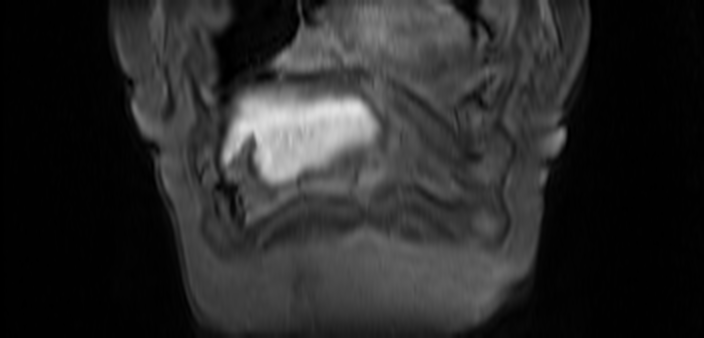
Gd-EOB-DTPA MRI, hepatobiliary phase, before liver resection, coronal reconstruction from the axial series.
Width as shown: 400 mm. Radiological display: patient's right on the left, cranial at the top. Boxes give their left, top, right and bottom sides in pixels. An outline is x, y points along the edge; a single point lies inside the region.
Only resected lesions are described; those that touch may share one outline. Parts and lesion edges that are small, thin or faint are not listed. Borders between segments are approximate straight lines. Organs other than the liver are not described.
{"segment II": "outline (319, 100) (356, 100) (363, 110) (262, 110) (262, 106) (316, 106)", "segment III": "outline (257, 111) (366, 111) (371, 130) (368, 136) (353, 136) (350, 142) (344, 142) (322, 163) (299, 168) (290, 179) (269, 179) (267, 174) (261, 179) (264, 170) (258, 167) (258, 149) (250, 125) (250, 117)", "segment IV": "outline (247, 100) (256, 100) (257, 104) (261, 106) (261, 110) (257, 110) (254, 115) (249, 117) (249, 125) (247, 130) (243, 131) (240, 136) (235, 136) (234, 133) (236, 130) (236, 122) (239, 121) (240, 117) (244, 114) (244, 107)"}
No resected lesion lies on this slice.